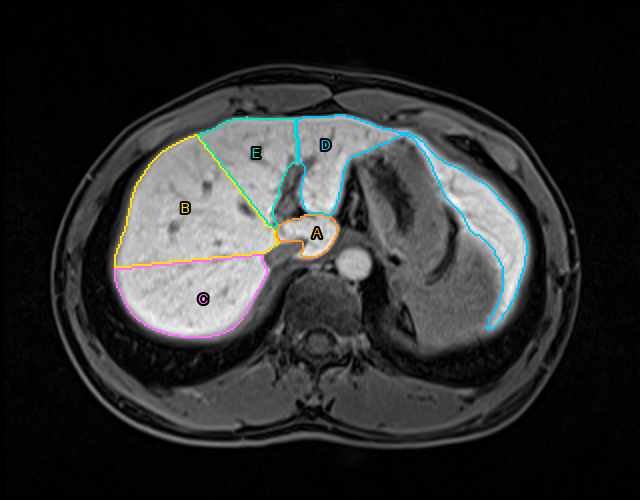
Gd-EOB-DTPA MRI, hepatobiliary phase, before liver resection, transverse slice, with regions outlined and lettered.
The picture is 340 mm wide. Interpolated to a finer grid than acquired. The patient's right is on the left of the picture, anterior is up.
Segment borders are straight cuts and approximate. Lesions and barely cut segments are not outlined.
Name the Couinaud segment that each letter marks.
A: segment I
B: segment VIII
C: segment VII
D: segment III
E: segment IV